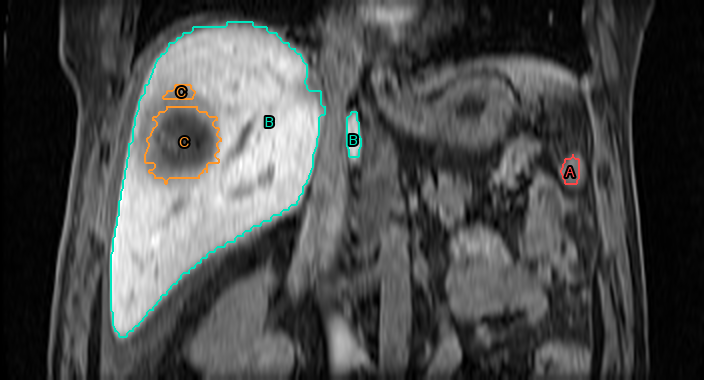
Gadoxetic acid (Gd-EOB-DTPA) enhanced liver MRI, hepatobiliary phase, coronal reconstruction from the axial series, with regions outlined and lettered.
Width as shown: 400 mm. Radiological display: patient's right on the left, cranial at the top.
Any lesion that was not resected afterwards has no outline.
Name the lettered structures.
A: spleen
B: liver
C: focal liver lesion (later resected)